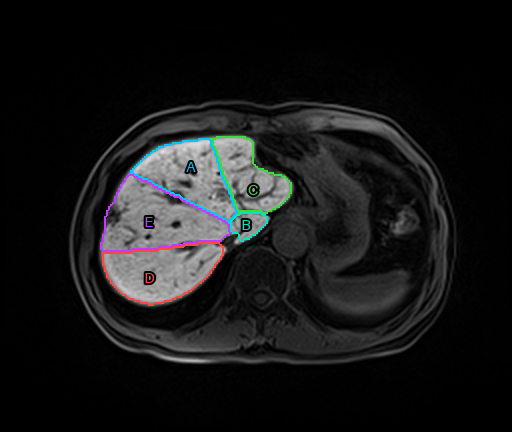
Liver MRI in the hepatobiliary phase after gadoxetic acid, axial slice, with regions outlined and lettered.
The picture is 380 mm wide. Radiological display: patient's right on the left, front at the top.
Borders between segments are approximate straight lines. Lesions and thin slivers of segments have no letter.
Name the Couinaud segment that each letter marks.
A: Couinaud segment IV
B: Couinaud segment I
C: Couinaud segment II
D: Couinaud segment VII
E: Couinaud segment VIII